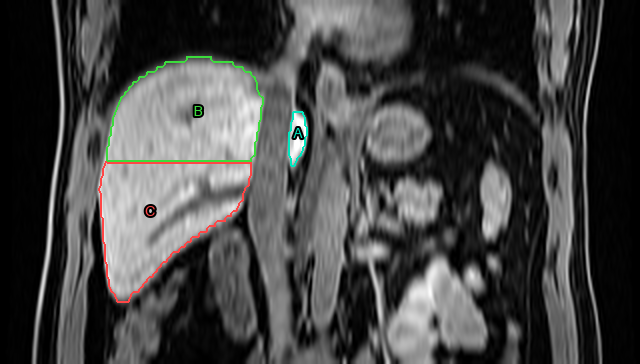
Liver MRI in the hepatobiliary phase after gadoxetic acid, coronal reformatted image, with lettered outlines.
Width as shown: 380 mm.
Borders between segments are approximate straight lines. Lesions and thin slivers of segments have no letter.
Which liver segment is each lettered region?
A: segment I (caudate lobe)
B: segment VIII (right anterior section, superior)
C: segment V (right anterior section, inferior)